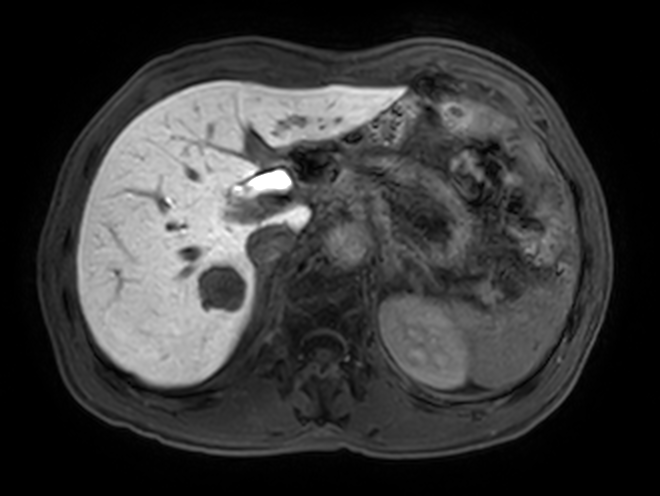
Gadoxetic acid (Gd-EOB-DTPA) enhanced liver MRI, hepatobiliary phase, axial image.
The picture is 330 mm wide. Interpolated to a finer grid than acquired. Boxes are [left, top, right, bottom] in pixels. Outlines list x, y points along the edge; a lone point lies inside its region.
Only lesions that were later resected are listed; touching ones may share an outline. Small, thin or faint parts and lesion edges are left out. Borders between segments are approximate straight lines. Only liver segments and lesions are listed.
Couinaud segment I occupies [270, 204, 309, 229]. Couinaud segment III: [246, 84, 401, 145]. Couinaud segment IV lies at outline 220,80 245,84 251,116 251,127 243,132 241,155 255,169 229,193 128,129 140,114 172,94. Couinaud segment VII is seen at [78, 246, 253, 385]. Couinaud segment VIII: outline 126,128 229,194 233,217 253,228 245,245 78,267 80,226 90,188 108,150. The liver lesion lies at [198, 264, 247, 311], in Couinaud segment VII, longest diameter 28 mm here, hypointense to the surrounding liver.